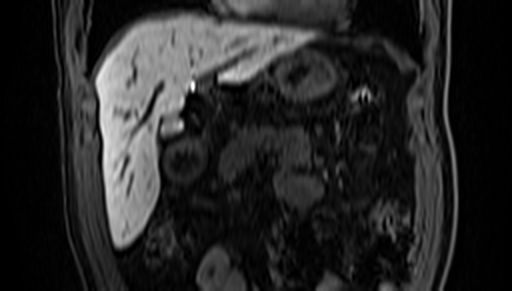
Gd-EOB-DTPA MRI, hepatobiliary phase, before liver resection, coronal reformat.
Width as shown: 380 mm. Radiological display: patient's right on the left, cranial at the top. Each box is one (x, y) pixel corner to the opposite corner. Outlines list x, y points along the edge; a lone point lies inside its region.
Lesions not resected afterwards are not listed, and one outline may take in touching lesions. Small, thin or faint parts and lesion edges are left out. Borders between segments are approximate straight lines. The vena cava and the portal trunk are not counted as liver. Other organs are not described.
{"liver": "outline 175,12 208,16 218,24 316,28 317,35 292,52 274,56 246,80 219,80 223,68 212,68 210,72 200,72 193,77 179,111 163,112 157,122 155,144 159,188 153,208 139,233 124,246 117,246 106,204 104,142 96,77 108,53 137,20 143,16 172,16"}